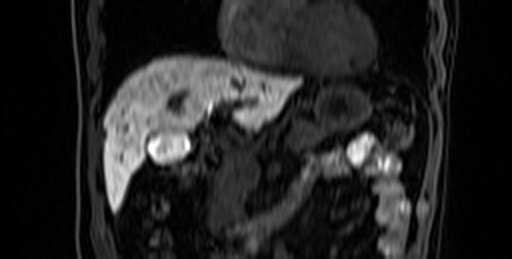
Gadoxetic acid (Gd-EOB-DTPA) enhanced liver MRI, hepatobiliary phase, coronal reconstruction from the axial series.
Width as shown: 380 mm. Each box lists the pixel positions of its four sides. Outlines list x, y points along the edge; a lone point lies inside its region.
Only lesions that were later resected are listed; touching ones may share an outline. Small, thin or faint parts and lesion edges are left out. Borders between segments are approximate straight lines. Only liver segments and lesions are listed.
On this slice:
- S2: (251, 87)
- S3: (247, 115)
- S4: (211, 82)
- S5: (124, 147)
- S8: (157, 92)
- Hepatic lesion: left=166, top=93, right=185, bottom=112; lying in S8; measuring 16 mm on this slice; hypointense relative to the liver